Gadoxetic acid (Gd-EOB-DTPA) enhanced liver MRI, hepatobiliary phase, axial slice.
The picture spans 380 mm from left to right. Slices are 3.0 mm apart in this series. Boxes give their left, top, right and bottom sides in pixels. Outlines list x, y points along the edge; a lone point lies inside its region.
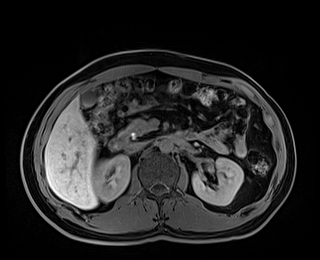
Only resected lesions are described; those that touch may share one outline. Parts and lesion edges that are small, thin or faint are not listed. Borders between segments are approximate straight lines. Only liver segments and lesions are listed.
Segment V lies at (70, 139). Segment VI is seen at (71, 180).
This slice passes through no resected lesion.